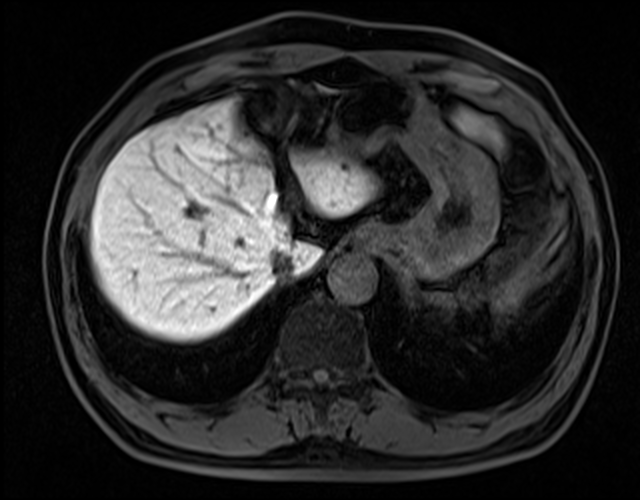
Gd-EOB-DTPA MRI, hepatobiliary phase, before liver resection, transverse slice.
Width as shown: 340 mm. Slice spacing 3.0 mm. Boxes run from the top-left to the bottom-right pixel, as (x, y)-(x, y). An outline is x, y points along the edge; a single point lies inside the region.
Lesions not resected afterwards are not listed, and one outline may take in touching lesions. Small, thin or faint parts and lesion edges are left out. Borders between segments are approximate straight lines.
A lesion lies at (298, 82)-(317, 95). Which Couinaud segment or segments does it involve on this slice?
Segment III.
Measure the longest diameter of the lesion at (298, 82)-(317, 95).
About 11 mm.
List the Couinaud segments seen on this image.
Segments I, III, IV, VII and VIII.
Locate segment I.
Outline (286, 232) (296, 238) (315, 242) (323, 248) (321, 259) (305, 275) (296, 275) (292, 258) (278, 251) (280, 236).
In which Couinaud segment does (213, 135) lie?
Segment IV.
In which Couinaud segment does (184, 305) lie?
Segment VII.